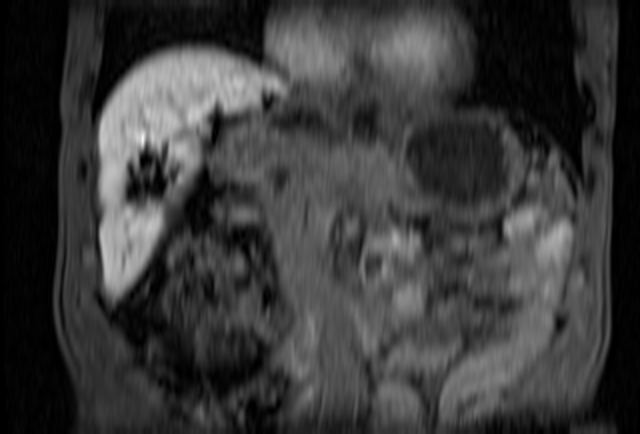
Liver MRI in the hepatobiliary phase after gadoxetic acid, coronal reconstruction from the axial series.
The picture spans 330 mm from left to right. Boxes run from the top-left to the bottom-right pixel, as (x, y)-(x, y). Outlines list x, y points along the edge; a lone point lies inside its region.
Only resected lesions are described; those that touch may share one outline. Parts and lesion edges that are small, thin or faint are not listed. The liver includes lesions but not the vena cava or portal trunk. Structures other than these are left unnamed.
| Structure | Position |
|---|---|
| liver | outline (161, 47) (222, 47) (257, 68) (272, 68) (289, 93) (265, 94) (262, 107) (243, 107) (240, 114) (211, 114) (196, 169) (167, 162) (166, 148) (145, 148) (138, 162) (127, 164) (127, 201) (168, 203) (169, 222) (147, 276) (137, 277) (116, 304) (107, 304) (98, 235) (98, 123) (126, 69) and point (185, 183) |